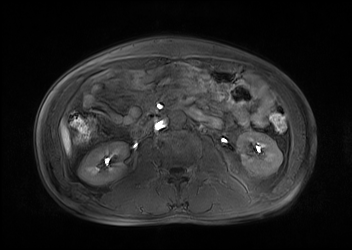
Gadoxetic acid (Gd-EOB-DTPA) enhanced liver MRI, hepatobiliary phase, axial image.
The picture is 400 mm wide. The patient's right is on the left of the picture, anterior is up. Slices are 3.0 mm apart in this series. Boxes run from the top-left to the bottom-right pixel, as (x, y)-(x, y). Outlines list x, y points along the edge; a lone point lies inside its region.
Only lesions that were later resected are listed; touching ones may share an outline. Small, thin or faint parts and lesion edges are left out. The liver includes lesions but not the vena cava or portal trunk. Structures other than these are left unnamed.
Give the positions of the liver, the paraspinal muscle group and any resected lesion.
Liver: outline (63, 128) (64, 128) (66, 130) (67, 134) (68, 135) (68, 138) (69, 139) (69, 147) (68, 148) (68, 149) (66, 149) (66, 147) (65, 146) (64, 141) (63, 140) (63, 137) (62, 136) (62, 129). Right paraspinal muscle group: (146, 202). Left paraspinal muscle group: (200, 199).
No lesion that was later resected is cut by this slice.